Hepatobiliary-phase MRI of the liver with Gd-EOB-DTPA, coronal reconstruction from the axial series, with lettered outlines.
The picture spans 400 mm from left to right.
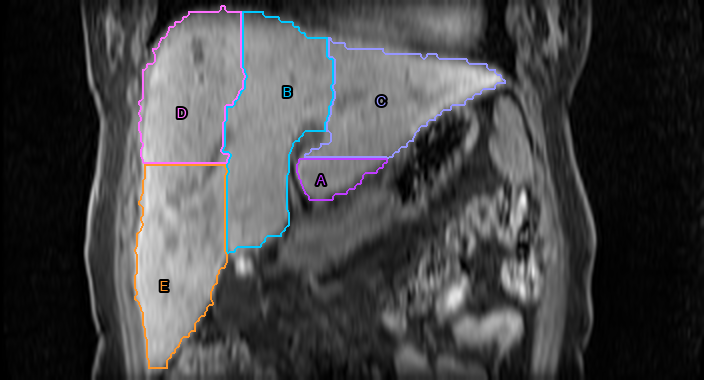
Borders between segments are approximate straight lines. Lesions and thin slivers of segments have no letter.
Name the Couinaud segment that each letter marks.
A: segment III
B: segment IV
C: segment II
D: segment VIII
E: segment V